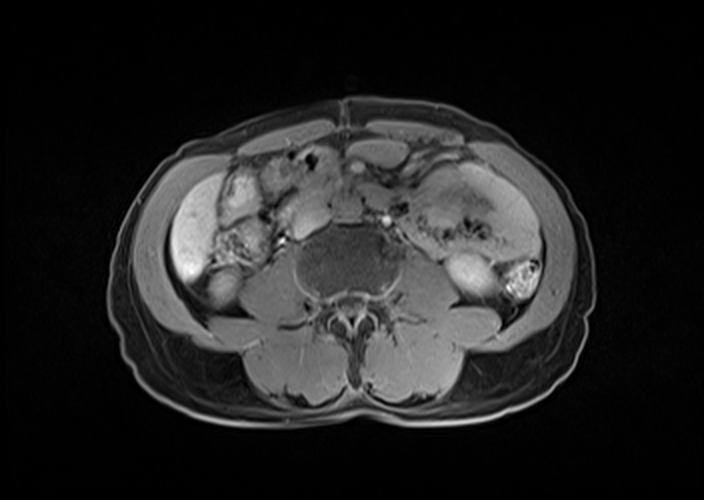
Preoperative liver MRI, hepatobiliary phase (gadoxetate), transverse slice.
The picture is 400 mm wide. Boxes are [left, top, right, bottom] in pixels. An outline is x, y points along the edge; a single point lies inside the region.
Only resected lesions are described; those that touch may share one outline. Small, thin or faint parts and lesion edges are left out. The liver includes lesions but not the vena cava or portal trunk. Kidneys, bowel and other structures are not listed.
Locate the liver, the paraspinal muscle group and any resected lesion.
Liver: [172, 176, 223, 281]. The right paraspinal muscle group occupies [246, 326, 345, 403]. Left paraspinal muscle group: [364, 322, 459, 399].
No resected lesion lies on this slice.